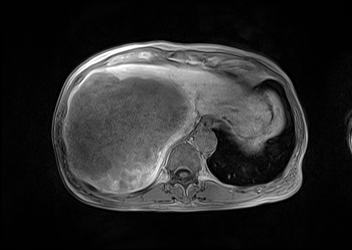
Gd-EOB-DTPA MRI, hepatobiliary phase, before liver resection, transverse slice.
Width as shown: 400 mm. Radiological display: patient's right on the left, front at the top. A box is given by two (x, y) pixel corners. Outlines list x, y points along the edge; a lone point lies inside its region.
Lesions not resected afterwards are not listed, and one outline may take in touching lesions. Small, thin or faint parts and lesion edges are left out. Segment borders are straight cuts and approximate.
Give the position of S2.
Outline (194, 70) (206, 72) (236, 84) (241, 91) (241, 94) (237, 98) (227, 102) (215, 112) (199, 112) (196, 108) and point (256, 115).
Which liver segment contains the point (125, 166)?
S7.
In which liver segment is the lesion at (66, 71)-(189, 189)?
S4, S7 and S8.
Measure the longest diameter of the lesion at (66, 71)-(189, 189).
About 147 mm.
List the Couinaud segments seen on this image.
S2, S4, S7 and S8.